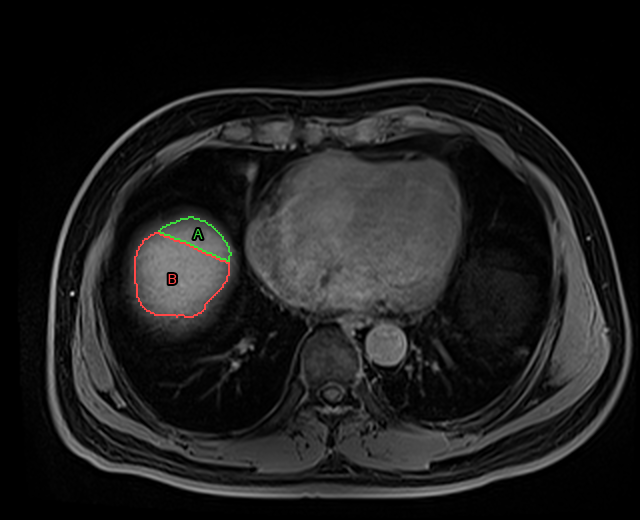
Preoperative liver MRI, hepatobiliary phase (gadoxetate), axial slice, with lettered outlines.
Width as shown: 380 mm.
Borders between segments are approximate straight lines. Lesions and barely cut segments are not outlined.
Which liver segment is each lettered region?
A: segment 4
B: segment 8